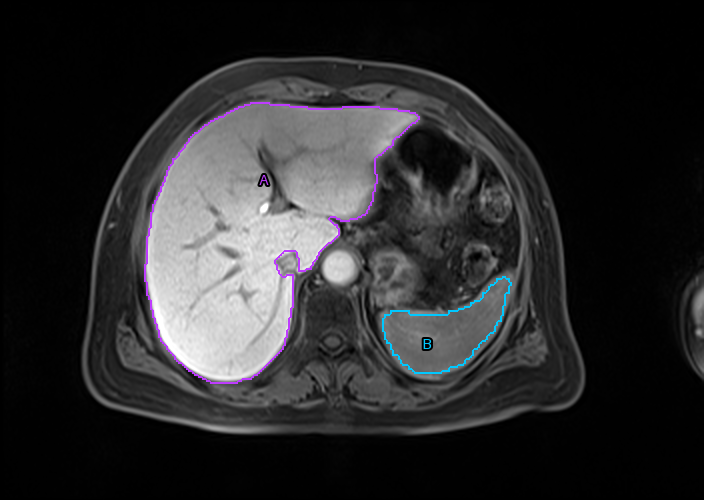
Hepatobiliary-phase MRI of the liver with Gd-EOB-DTPA, axial image, with regions outlined and lettered.
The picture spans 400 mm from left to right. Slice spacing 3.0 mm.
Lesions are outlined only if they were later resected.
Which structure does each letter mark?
A: liver
B: spleen